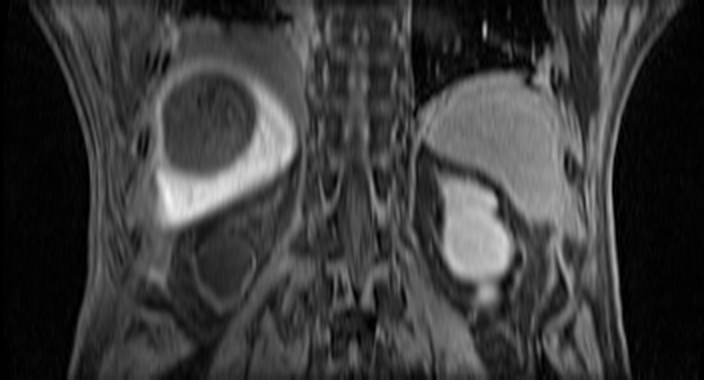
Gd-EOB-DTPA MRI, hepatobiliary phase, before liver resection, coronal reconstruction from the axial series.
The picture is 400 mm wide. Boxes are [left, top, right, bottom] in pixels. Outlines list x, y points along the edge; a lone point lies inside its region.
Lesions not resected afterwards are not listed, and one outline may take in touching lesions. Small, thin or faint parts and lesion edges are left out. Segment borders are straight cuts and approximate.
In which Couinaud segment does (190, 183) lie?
Segment 6.
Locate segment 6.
Outline 156,153 289,153 289,156 271,178 263,178 260,184 233,194 230,200 224,200 214,210 193,215 190,221 161,221 156,209 160,204 160,164 154,162.
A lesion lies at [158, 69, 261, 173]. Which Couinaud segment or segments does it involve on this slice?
Segment 7 with extension into segment 6.
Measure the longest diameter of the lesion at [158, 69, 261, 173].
About 70 mm.
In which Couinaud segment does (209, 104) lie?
Segment 7.
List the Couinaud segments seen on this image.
Segments 6 and 7.